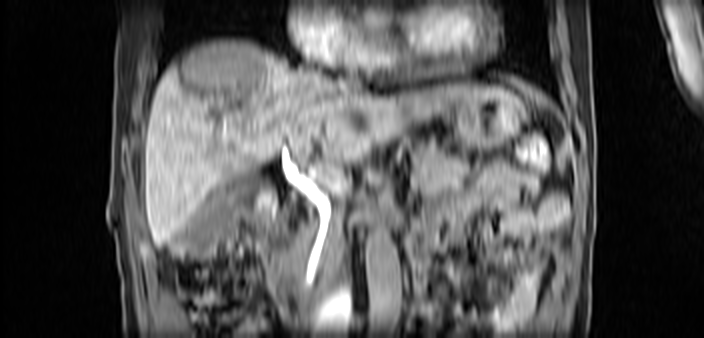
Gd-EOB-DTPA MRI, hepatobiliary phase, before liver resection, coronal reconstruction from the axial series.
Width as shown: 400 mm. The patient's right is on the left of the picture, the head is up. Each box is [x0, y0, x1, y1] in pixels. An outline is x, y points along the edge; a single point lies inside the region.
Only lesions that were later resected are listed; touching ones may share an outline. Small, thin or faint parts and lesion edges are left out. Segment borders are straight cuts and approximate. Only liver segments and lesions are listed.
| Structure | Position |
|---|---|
| S1 | outline 333,111 354,111 359,117 369,143 363,157 326,157 322,151 316,133 |
| S2 | outline 336,90 376,95 379,100 408,100 423,90 464,90 465,93 430,115 411,115 401,130 392,136 367,137 354,110 336,110 |
| S4 | outline 286,74 314,74 317,79 324,79 327,85 335,85 335,110 321,122 315,136 286,136 |
| S5 | outline 146,153 268,153 269,157 262,163 243,168 240,173 229,173 226,179 218,179 185,225 175,231 168,242 157,242 146,204 |
| S8 | outline 203,42 254,42 257,48 265,48 285,70 287,130 285,136 277,138 270,153 146,152 152,107 162,75 168,72 175,58 180,58 188,48 200,48 |
| focal liver lesion | outline 203,42 254,42 257,48 265,48 269,59 267,72 273,77 262,94 251,96 258,110 229,110 223,120 202,120 200,107 204,101 180,88 176,70 182,67 189,53 198,51; lying in S8; longest diameter 56 mm here; hypointense relative to the liver |